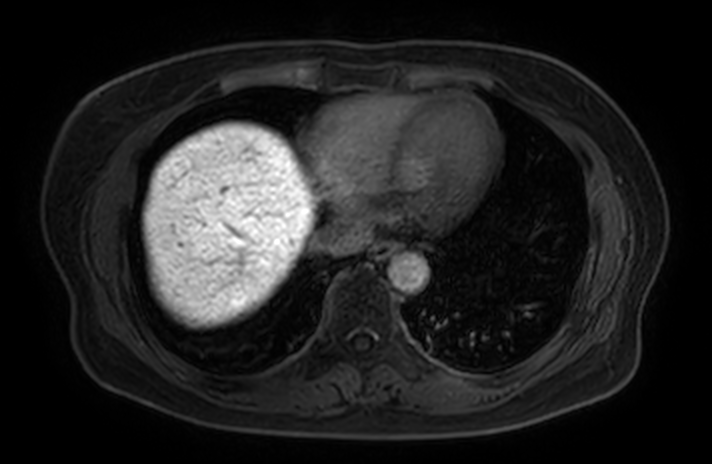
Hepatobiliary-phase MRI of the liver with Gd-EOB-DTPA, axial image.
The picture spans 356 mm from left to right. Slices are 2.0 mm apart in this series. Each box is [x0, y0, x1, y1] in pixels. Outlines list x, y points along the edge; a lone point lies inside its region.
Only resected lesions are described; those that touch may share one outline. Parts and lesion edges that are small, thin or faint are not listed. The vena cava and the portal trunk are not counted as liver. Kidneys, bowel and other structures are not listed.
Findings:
- Liver: [144, 124, 311, 325]
No resected lesion lies on this slice.